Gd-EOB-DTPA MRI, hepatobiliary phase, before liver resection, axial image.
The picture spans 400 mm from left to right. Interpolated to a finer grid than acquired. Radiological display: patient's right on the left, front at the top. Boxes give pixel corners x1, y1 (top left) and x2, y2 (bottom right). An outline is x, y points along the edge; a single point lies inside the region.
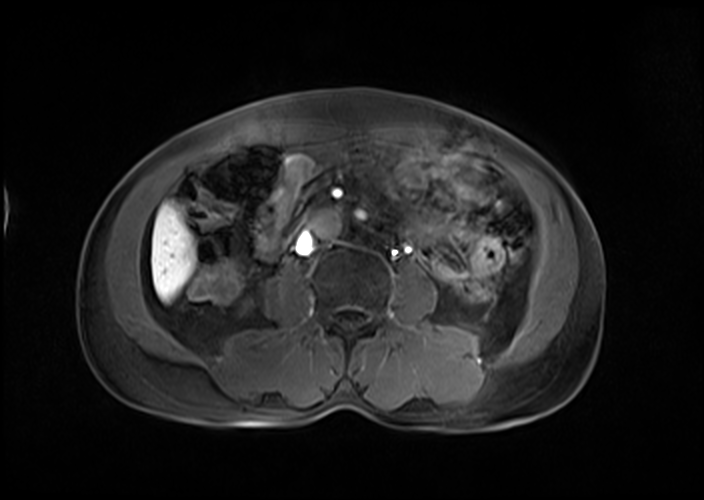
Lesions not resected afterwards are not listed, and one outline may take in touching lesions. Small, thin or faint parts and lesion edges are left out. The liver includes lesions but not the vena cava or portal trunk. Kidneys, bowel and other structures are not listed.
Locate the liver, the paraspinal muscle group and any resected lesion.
The liver lies at outline 162,204 173,204 179,221 195,238 193,273 177,290 171,303 164,303 158,297 152,275 152,236 156,212. Right paraspinal muscle group: outline 292,334 304,340 337,340 341,344 341,377 335,385 331,384 331,391 320,387 321,397 315,401 292,403 279,391 260,391 251,397 242,397 214,377 214,368 226,354 247,352. Left paraspinal muscle group: outline 392,336 419,336 467,352 479,364 481,372 471,399 436,403 431,397 414,397 395,409 382,409 377,403 366,401 366,390 356,389 348,379 348,360 358,342 387,340.
No lesion that was later resected is cut by this slice.